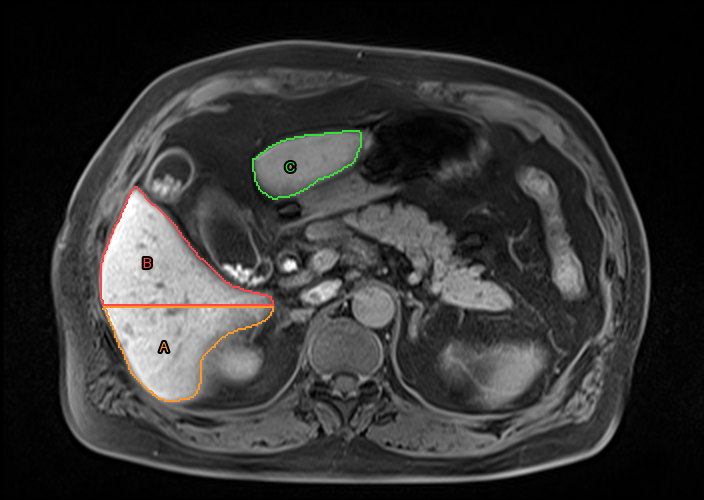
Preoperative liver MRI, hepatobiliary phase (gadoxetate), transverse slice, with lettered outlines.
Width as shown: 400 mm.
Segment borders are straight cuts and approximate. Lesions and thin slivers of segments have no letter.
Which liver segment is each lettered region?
A: Couinaud segment VI
B: Couinaud segment V
C: Couinaud segment III